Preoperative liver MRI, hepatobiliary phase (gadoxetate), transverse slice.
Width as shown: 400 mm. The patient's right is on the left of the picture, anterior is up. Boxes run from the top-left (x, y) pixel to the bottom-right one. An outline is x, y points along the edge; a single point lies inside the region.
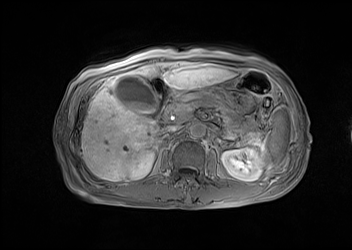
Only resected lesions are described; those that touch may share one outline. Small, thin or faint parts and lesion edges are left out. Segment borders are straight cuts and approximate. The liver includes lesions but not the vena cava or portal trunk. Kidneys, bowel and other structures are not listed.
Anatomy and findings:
- Liver: box (82, 79) to (154, 181) and point (148, 70) and box (164, 66) to (237, 89)
- Spleen: (269, 110) to (287, 160)
- Right paraspinal muscle group: (147, 192)
- Left paraspinal muscle group: (211, 194)